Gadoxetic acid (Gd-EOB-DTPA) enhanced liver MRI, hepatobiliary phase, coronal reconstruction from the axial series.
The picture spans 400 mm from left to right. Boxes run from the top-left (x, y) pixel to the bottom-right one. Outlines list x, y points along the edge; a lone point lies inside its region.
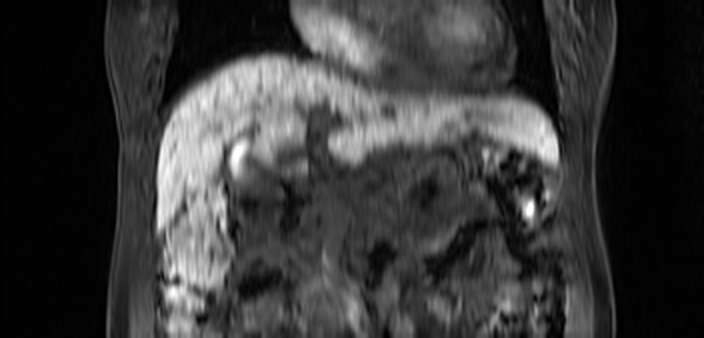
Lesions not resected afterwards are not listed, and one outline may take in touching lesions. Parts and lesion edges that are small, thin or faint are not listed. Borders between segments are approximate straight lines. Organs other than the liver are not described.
Couinaud segment II is seen at outline 337,79 348,79 351,85 367,85 369,90 392,90 395,95 494,95 497,100 504,100 508,95 511,100 528,100 531,106 538,106 549,120 349,121 346,115 334,110. Couinaud segment III is seen at outline 351,121 550,121 559,162 543,163 538,152 495,142 472,127 466,136 445,136 442,142 369,147 360,163 345,163 328,146 328,133. Couinaud segment IV occupies outline 278,53 295,63 312,63 335,80 333,110 305,110 299,117 313,157 310,163 291,165 307,170 292,179 277,179 266,159 252,151 259,137 280,125. Couinaud segment V: outline 171,121 278,121 279,125 276,131 259,136 256,142 228,142 211,178 183,191 173,207 169,225 161,228 160,236 156,225 158,159 162,138. Couinaud segment VIII occupies outline 255,53 277,53 277,120 172,120 172,112 194,85 200,85 203,79 224,69 227,63 234,63 237,58 252,58. The liver lesion is seen at outline 293,137 295,138 295,141 299,143 301,148 313,149 313,157 311,162 293,163 290,168 271,168 270,165 274,162 272,154 280,146 280,143 290,143, in Couinaud segment IV, longest diameter 27 mm here, hypointense to the surrounding liver.